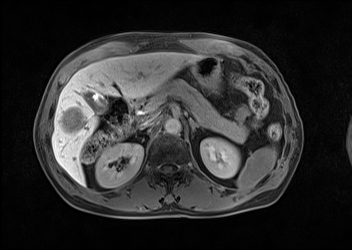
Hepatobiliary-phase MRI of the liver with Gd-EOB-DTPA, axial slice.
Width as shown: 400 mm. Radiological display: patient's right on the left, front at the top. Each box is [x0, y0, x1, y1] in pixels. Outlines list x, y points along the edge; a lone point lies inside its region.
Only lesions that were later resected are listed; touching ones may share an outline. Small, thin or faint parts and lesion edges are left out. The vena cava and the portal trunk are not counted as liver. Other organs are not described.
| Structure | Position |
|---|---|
| liver | outline 150,52 189,53 202,55 202,58 182,67 155,89 138,97 125,96 119,85 116,88 119,96 108,96 91,86 81,89 82,98 99,117 79,155 86,184 83,187 57,162 52,148 53,118 60,93 71,78 86,66 110,58 |
| spleen | outline 262,149 272,150 272,163 268,167 268,169 256,181 253,187 247,187 240,180 241,173 243,172 246,162 249,160 250,156 259,152 |
| right paraspinal muscle group (erector spinae) | outline 142,180 144,180 146,185 151,189 153,189 155,186 163,189 164,193 157,200 158,206 156,208 125,208 112,205 106,200 110,197 117,197 121,195 127,196 128,193 |
| left paraspinal muscle group (erector spinae) | outline 192,180 198,181 207,187 211,192 214,191 218,193 221,197 230,197 230,202 215,208 181,206 179,204 181,197 173,194 173,188 175,185 180,188 186,188 |
| focal liver lesion | outline 70,107 79,107 82,110 83,124 79,129 68,133 63,129 62,123 63,114; 33 mm across on this slice; darker than the surrounding parenchyma |